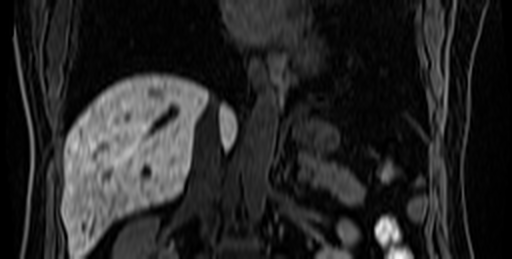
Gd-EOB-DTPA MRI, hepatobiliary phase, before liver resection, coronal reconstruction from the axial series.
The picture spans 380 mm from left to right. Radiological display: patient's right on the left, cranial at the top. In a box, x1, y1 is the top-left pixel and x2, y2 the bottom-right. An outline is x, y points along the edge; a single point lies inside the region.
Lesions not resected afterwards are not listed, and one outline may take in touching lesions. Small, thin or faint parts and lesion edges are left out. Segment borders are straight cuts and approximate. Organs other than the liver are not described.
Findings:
- Couinaud segment I: outline 223,105 226,105 235,114 237,122 237,132 233,138 233,144 228,149 224,148 220,136 220,110
- Couinaud segment V: outline 66,150 161,150 163,154 177,154 167,160 171,166 179,167 177,176 183,178 183,184 173,197 151,201 149,205 129,209 118,218 112,218 81,258 70,258 68,231 62,217
- Couinaud segment VI: outline 162,150 191,150 189,168 184,177 178,176 180,167 171,165 168,160 169,158 176,158 178,154 163,153
- Couinaud segment VII: outline 147,73 180,77 205,90 207,99 193,126 191,149 162,149 160,142 164,138 160,134 164,130 160,122 168,114 147,100 142,95 144,86 132,79
- Couinaud segment VIII: outline 131,77 137,85 143,86 141,95 167,114 159,122 163,130 159,134 163,138 159,142 161,149 66,149 66,138 72,126 88,106 107,89